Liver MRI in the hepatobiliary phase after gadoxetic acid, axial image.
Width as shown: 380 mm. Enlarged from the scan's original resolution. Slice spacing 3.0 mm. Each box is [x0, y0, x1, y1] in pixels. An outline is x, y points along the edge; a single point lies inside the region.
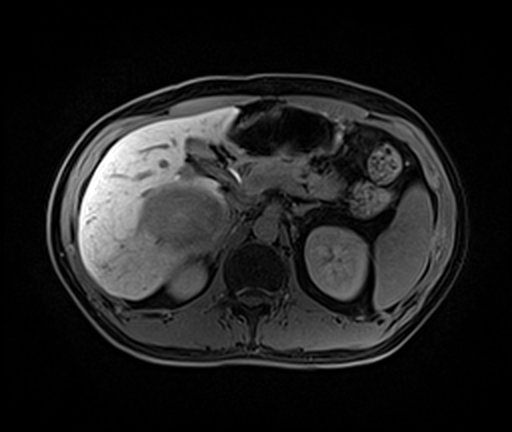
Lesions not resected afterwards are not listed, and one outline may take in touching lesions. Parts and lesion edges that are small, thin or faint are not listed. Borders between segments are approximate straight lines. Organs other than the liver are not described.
Couinaud segment IV is seen at outline 220,108 235,108 237,110 235,117 229,122 225,130 223,139 206,141 199,137 188,137 180,118 197,116. Couinaud segment V is seen at outline 178,118 187,134 183,146 185,167 196,176 209,178 217,184 227,202 227,215 84,197 96,168 116,142 144,126. Couinaud segment VI: outline 84,198 172,210 211,212 227,216 227,221 207,249 184,257 151,293 130,299 106,291 88,271 82,259 80,210. The lesion occupies outline 166,184 205,186 223,202 225,223 207,243 176,245 156,239 140,227 140,206 156,188, in Couinaud segment VI with extension into Couinaud segment V, 65 mm across on this slice, hypointense to the surrounding liver.